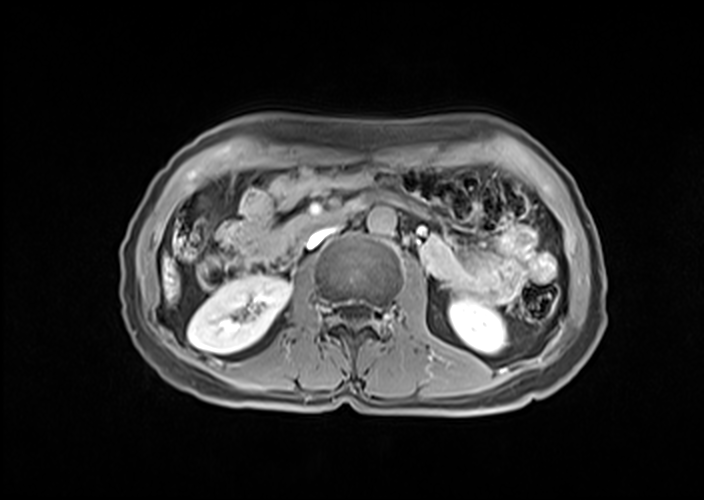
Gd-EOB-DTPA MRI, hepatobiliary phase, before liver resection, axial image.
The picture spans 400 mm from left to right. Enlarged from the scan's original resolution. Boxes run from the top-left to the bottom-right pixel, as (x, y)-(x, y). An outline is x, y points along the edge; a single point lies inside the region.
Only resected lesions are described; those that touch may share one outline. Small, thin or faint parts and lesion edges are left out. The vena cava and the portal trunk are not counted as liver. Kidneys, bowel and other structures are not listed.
The liver occupies (162, 250)-(179, 303). Right back muscle group (paraspinal): (226, 340)-(347, 393). The left back muscle group (paraspinal) occupies (358, 346)-(491, 397).
This slice passes through no resected lesion.